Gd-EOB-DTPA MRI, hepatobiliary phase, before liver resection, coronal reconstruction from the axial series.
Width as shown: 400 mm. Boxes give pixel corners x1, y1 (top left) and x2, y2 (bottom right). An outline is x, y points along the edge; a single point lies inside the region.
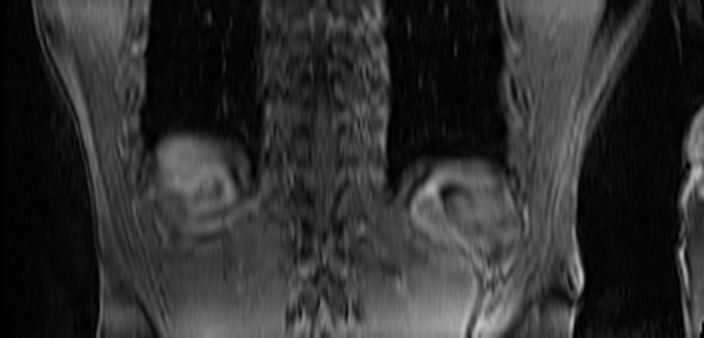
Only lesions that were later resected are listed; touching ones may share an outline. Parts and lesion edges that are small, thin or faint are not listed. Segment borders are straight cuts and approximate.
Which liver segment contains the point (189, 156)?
Segment VII.
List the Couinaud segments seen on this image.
Segment VII.